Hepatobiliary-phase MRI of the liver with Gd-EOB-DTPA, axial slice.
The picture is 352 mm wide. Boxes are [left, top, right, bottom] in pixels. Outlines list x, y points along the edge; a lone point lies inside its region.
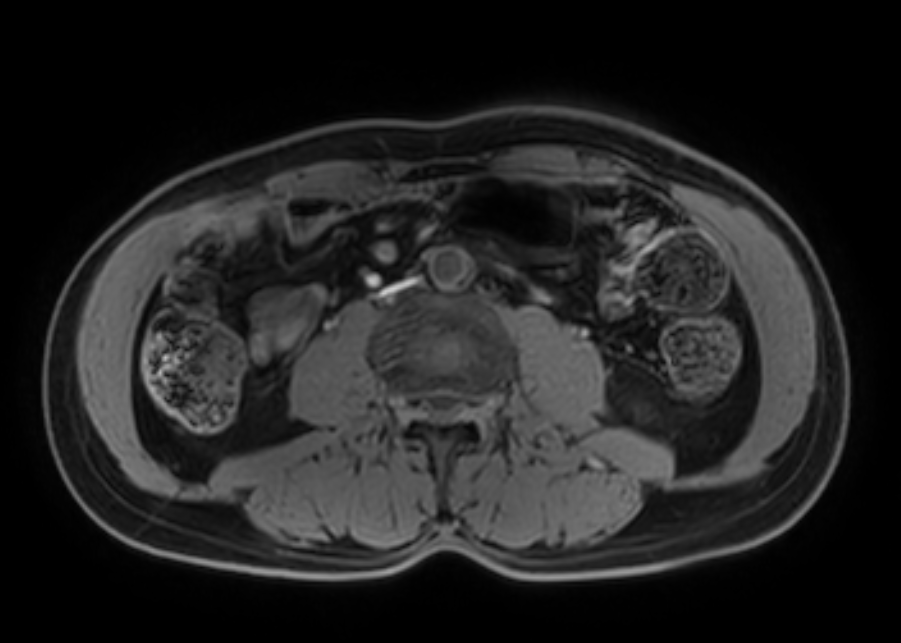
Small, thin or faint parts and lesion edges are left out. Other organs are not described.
The right back muscle group (paraspinal) occupies outline 335,444 357,469 387,468 403,455 424,459 410,468 430,480 436,510 414,538 375,546 350,530 337,537 322,523 330,543 298,546 251,522 246,500 255,489 295,464 319,465. The left back muscle group (paraspinal) lies at outline 496,451 508,472 536,463 566,477 623,475 638,482 644,504 626,528 593,542 567,545 565,528 551,545 488,540 466,514 480,502 474,496 451,507 449,485 460,458 489,460.